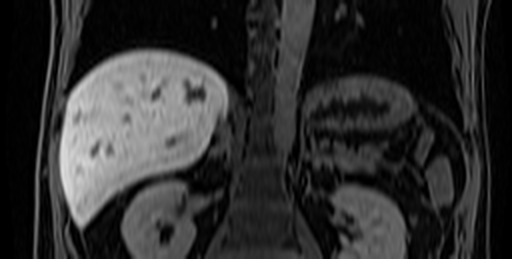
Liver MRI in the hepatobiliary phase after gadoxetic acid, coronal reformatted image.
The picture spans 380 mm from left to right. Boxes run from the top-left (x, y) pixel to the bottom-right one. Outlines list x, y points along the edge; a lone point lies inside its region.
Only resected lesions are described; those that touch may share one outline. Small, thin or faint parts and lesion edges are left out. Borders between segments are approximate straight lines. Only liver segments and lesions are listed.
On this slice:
- Couinaud segment V: (97, 158)
- Couinaud segment VI: (194, 135)
- Couinaud segment VII: (200, 93)
- Couinaud segment VIII: (133, 86)
- Liver lesion: (72, 113) to (79, 124); lying in Couinaud segment VIII, extending into Couinaud segment V; measuring 9 mm on this slice; hypointense relative to the liver